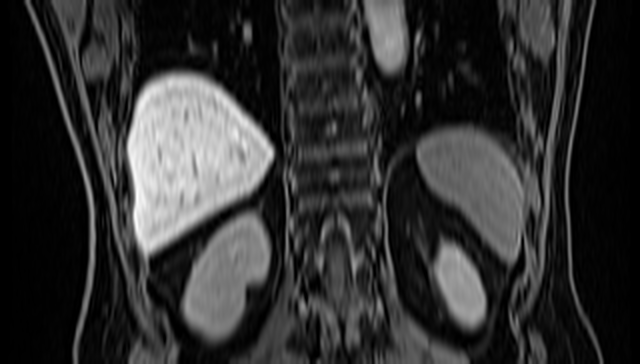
Hepatobiliary-phase MRI of the liver with Gd-EOB-DTPA, coronal reconstruction from the axial series.
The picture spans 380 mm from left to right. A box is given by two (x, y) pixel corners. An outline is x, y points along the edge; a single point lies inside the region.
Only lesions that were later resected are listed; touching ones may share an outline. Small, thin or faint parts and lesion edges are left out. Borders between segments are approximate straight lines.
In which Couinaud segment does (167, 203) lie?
Couinaud segment VI.
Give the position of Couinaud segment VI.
Outline (132, 172) (263, 172) (263, 175) (246, 196) (239, 196) (218, 211) (211, 211) (203, 221) (195, 221) (186, 232) (180, 232) (172, 242) (167, 242) (156, 252) (143, 252) (134, 226) (136, 193).
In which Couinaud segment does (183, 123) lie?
Couinaud segment VII.
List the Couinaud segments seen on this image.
Couinaud segments VI and VII.